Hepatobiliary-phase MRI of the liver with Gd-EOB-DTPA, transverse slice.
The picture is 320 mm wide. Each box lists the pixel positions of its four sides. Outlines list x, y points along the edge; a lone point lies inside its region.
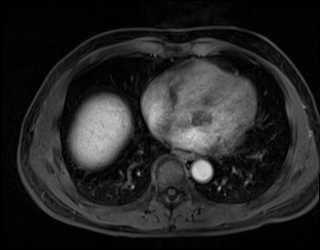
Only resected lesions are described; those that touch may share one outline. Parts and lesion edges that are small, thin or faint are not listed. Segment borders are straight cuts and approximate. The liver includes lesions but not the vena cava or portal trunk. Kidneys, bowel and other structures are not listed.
The liver occupies left=73, top=97, right=126, bottom=162.